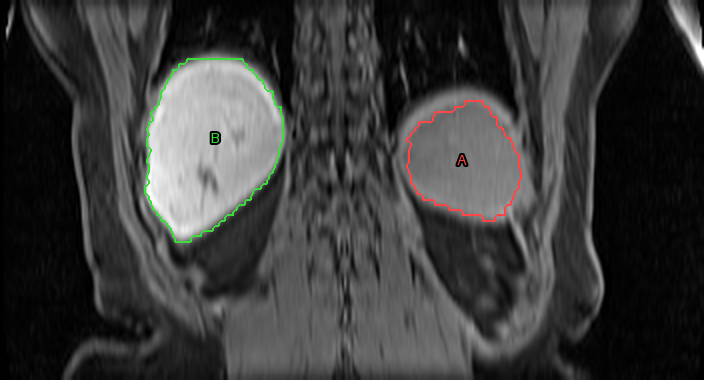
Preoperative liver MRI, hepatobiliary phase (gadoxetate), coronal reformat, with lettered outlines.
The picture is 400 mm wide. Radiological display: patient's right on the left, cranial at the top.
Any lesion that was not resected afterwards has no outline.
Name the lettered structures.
A: spleen
B: liver